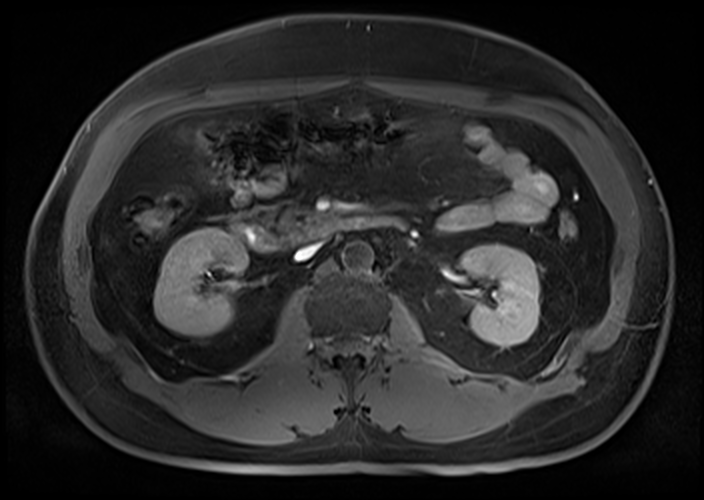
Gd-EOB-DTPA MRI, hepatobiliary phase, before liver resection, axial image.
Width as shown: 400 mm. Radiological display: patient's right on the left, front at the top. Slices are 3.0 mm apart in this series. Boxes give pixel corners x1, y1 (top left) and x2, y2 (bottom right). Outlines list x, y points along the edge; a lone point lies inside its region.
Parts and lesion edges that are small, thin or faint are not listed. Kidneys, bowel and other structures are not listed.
The right paraspinal musculature is seen at x1=182 y1=368 x2=345 y2=443. The left paraspinal musculature lies at x1=360 y1=364 x2=511 y2=441.